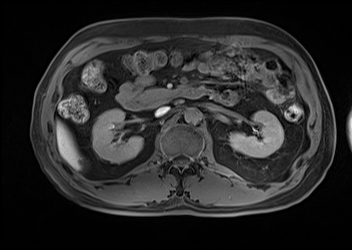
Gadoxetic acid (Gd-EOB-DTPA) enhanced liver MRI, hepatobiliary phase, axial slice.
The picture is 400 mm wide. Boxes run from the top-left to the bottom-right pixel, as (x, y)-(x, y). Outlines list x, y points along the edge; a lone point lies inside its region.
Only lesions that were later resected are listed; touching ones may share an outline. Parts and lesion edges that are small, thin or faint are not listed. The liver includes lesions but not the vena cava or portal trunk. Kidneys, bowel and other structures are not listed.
Liver: (56, 121)-(82, 170). Right paraspinal musculature: (100, 171)-(176, 202). The left paraspinal musculature lies at (185, 173)-(262, 205).
This slice passes through no resected lesion.